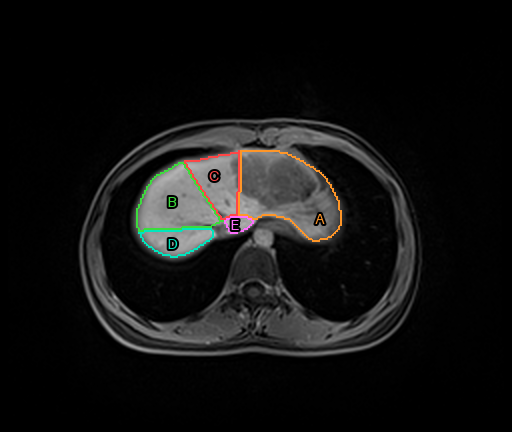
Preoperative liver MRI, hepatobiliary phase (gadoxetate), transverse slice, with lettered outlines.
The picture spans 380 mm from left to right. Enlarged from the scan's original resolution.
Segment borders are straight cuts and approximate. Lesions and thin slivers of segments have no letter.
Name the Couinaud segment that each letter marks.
A: segment 2
B: segment 8
C: segment 4
D: segment 7
E: segment 1